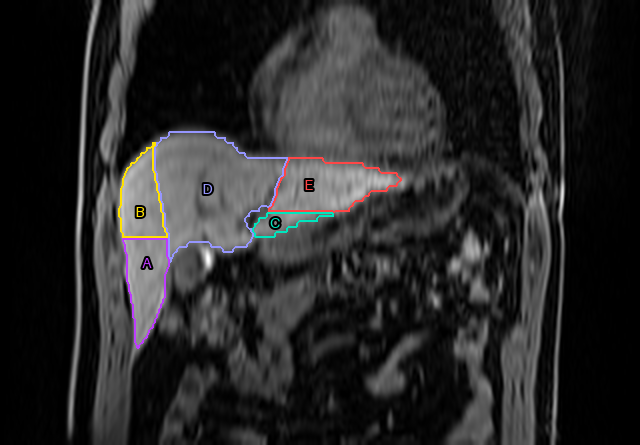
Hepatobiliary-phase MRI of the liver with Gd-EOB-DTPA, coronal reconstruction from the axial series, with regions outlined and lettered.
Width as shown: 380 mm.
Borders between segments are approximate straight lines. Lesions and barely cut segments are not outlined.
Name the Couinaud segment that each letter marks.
A: segment 5
B: segment 8
C: segment 3
D: segment 4
E: segment 2